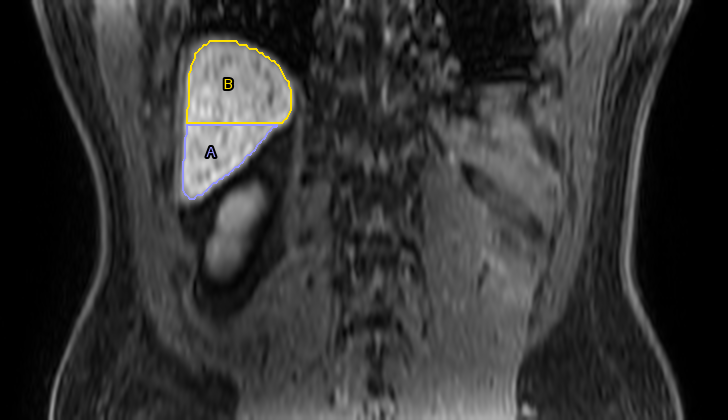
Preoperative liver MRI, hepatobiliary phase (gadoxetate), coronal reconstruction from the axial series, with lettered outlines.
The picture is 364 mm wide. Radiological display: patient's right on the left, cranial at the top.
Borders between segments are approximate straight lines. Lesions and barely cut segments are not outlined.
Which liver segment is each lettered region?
A: segment 6
B: segment 7